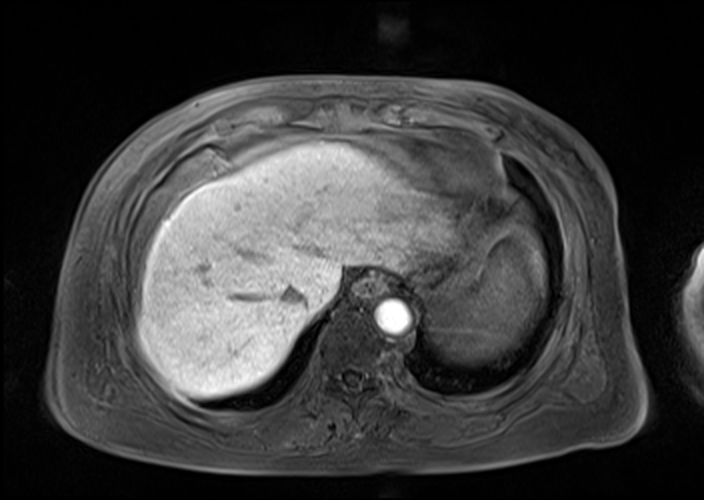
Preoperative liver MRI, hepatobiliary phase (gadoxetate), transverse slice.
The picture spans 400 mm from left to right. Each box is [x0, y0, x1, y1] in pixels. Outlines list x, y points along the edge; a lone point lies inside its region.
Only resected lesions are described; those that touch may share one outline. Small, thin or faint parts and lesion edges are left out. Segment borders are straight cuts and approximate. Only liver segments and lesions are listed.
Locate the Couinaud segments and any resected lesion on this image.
Couinaud segment I lies at (317, 280). Couinaud segment II: (355, 210). Couinaud segment IV lies at (257, 211). Couinaud segment VII lies at (205, 348). Couinaud segment VIII lies at (185, 263).
No lesion that was later resected is cut by this slice.